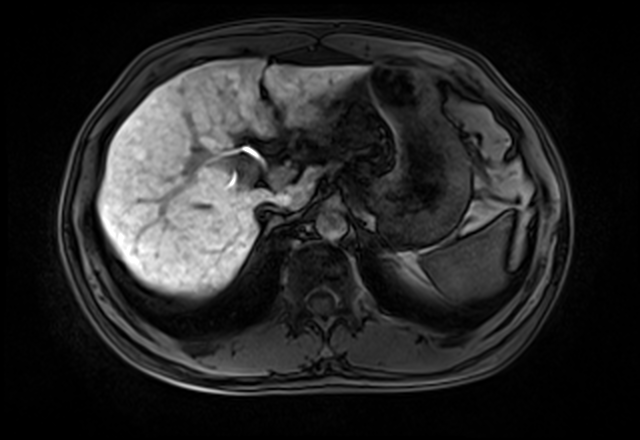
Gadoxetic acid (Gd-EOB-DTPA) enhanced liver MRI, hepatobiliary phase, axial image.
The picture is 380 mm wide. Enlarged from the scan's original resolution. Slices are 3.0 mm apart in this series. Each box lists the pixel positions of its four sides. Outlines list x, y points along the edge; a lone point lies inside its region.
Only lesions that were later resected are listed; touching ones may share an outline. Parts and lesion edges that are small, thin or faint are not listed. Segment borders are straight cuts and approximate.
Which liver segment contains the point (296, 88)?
S3.
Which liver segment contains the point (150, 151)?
S8.
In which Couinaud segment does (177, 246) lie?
S7.
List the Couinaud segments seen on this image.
S1, S3, S4, S7 and S8.
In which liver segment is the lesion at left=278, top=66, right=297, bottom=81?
S3.
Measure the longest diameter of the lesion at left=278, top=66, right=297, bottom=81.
About 12 mm.